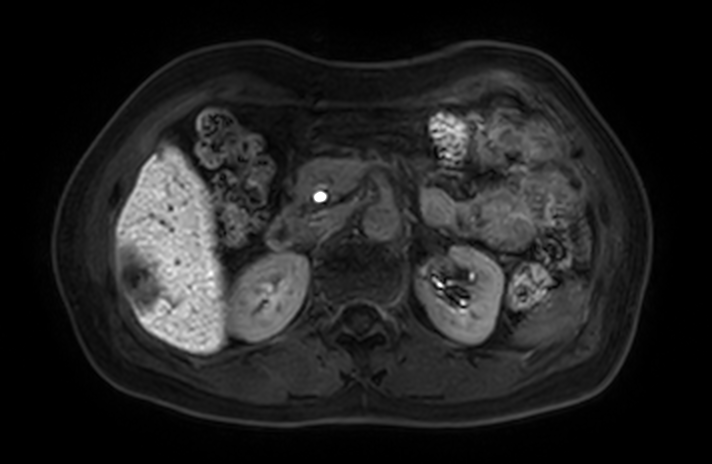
Gadoxetic acid (Gd-EOB-DTPA) enhanced liver MRI, hepatobiliary phase, axial image.
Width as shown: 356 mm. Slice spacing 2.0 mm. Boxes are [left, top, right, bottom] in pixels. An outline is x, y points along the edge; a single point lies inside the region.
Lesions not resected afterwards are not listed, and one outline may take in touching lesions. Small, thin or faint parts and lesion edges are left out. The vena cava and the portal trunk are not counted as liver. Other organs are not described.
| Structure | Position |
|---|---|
| liver | [116, 148, 221, 351] |
| spleen | outline 572,282 577,282 581,286 581,299 575,315 547,339 522,341 518,337 520,326 523,326 544,302 553,298 562,288 567,288 |
| right paraspinal muscle group | [208, 340, 357, 401] |
| left paraspinal muscle group | [374, 340, 519, 397] |
| lesion | [122, 244, 159, 311]; longest diameter 36 mm here; hypointense to the surrounding liver |